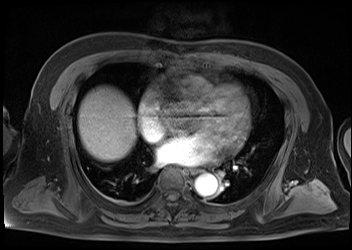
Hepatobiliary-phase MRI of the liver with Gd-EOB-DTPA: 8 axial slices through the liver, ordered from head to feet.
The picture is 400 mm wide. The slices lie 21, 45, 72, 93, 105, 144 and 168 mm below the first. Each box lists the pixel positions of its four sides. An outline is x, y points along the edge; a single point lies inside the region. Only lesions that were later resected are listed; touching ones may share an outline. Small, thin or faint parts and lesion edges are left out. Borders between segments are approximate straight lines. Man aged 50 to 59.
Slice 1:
Cuts Couinaud segments IV, VII and VIII.
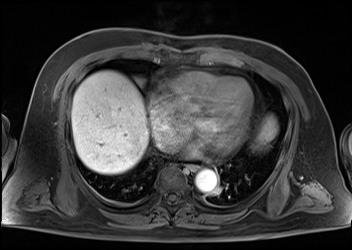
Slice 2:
Cuts Couinaud segments IV, VII and VIII.
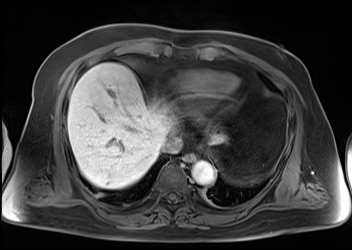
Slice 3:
Cuts Couinaud segments II, IV, VII and VIII.
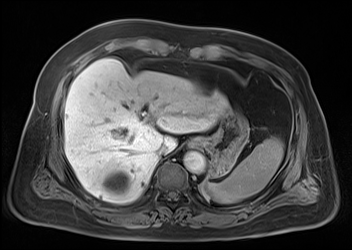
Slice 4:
Cuts Couinaud segments I, II, IV, VII and VIII. Liver lesion at left=200, top=81, right=214, bottom=95, in Couinaud segment II, longest diameter 18 mm here, hypointense relative to the liver.
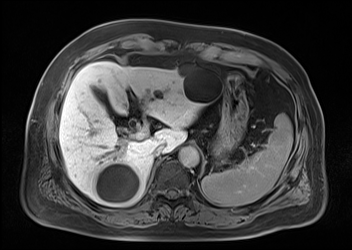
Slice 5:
Cuts Couinaud segments I, II, IV, V and VI. Liver lesion at left=178, top=62, right=222, bottom=103, located in Couinaud segment II, measuring 58 mm on this slice, hypointense to the surrounding liver.
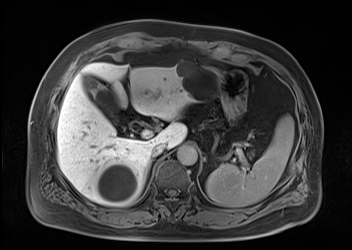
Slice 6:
Cuts Couinaud segments I, III, IV, V and VI. Liver lesion at left=176, top=61, right=217, bottom=100, in Couinaud segment III, measuring 56 mm on this slice, hypointense to the surrounding liver.
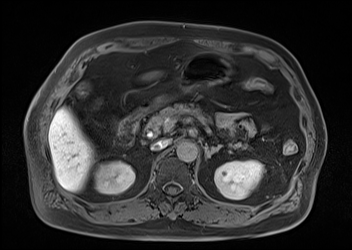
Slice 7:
Cuts Couinaud segments V and VI.
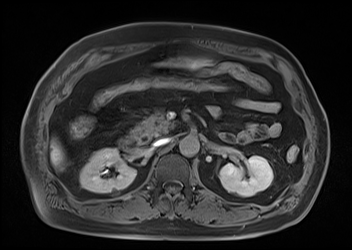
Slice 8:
Cuts Couinaud segment VI.
Summary: liver lesion in Couinaud segments II and III, up to 58 mm across; later resected. Pathology result on record: hepatic cyst.